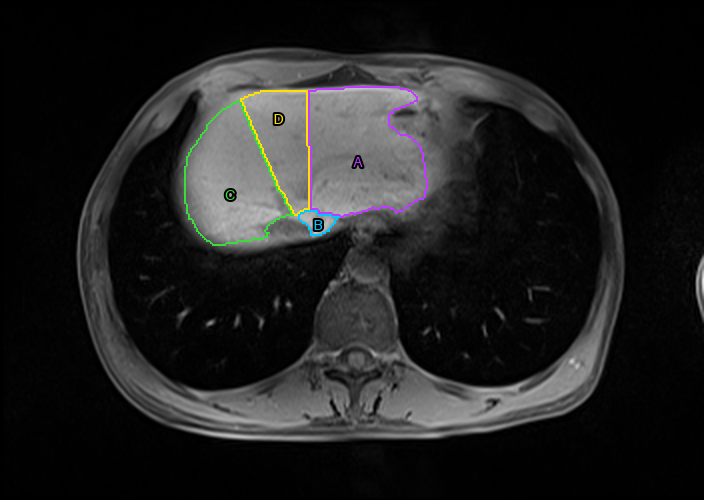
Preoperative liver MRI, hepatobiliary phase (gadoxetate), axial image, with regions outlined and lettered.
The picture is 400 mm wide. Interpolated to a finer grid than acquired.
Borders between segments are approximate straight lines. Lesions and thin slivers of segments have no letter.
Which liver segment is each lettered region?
A: segment 2
B: segment 1
C: segment 8
D: segment 4